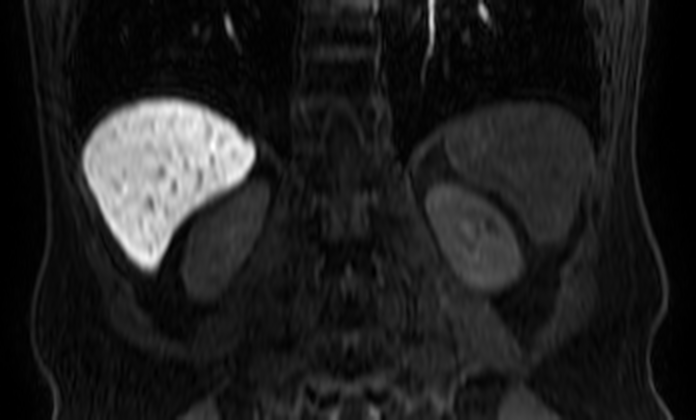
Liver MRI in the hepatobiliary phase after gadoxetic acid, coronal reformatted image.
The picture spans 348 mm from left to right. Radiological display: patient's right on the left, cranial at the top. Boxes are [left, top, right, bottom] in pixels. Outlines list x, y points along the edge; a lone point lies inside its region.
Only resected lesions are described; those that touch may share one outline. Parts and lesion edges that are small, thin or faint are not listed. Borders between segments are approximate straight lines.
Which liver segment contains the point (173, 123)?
Segment VII (right posterior section, superior).
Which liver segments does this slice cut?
Segments VI and VII.
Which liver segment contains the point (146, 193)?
Segment VI (right posterior section, inferior).